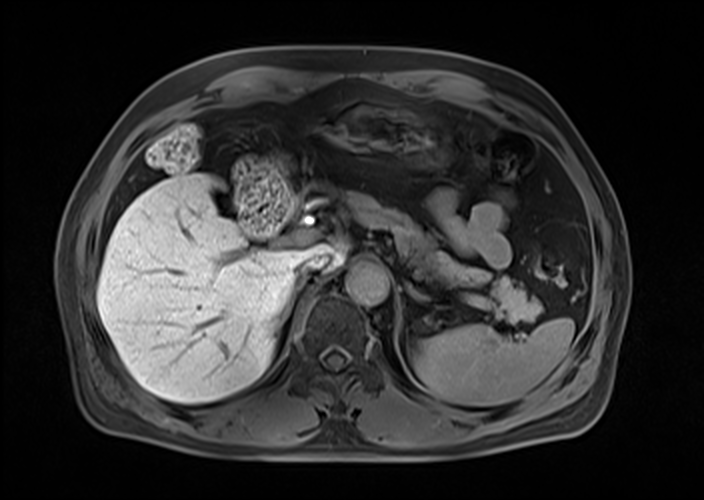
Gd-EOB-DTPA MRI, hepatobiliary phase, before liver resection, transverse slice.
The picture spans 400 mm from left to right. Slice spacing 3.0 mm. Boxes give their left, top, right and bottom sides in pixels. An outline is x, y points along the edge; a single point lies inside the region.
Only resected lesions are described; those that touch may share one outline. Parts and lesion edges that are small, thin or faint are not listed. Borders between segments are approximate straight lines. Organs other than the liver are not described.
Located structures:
- Segment I (caudate lobe): outline (314, 244) (327, 244) (333, 248) (334, 252) (339, 250) (343, 254) (343, 265) (332, 265) (331, 255) (320, 255) (319, 257) (312, 257) (311, 259) (304, 259) (303, 261) (298, 261) (296, 259) (296, 252) (307, 250)
- Segment V (right anterior section, inferior): outline (188, 174) (213, 174) (227, 182) (223, 189) (210, 187) (207, 190) (217, 215) (239, 226) (246, 248) (295, 254) (293, 283) (98, 283) (106, 242) (122, 212) (144, 190) (172, 176)
- Segment VI (right posterior section, inferior): outline (98, 284) (293, 284) (293, 291) (279, 312) (273, 332) (275, 349) (271, 363) (255, 381) (221, 399) (178, 403) (142, 389) (124, 369) (100, 319) (96, 303)
This slice passes through no resected lesion.